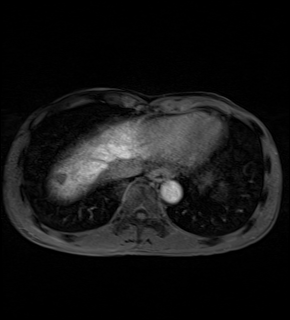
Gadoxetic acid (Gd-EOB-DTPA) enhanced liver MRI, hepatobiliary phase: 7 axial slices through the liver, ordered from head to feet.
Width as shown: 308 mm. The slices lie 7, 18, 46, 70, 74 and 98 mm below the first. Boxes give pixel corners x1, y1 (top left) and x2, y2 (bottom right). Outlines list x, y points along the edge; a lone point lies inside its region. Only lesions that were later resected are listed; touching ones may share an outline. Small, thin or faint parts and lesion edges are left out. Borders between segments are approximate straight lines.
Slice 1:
Shows segments II, IV and VIII. Lesion 1 at x1=53 y1=172 x2=66 y2=184, located in segment VIII, 16 mm across on this slice, hypointense to the surrounding liver.
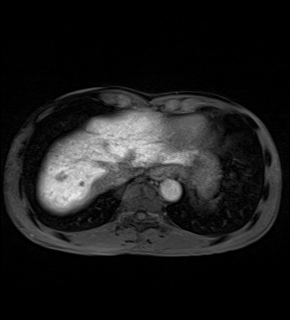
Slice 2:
Shows segments II, IV, VII and VIII. Lesion 1 at x1=54 y1=170 x2=67 y2=181, located in segment VIII, 14 mm across on this slice, hypointense relative to the liver.
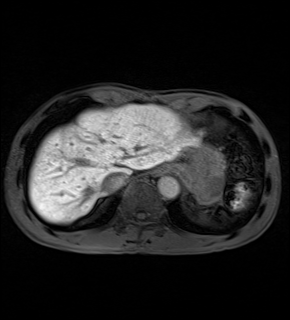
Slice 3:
Shows segments I, II, IV, VII and VIII.
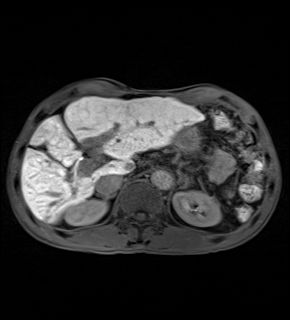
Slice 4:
Shows segments I, III, IV, VII and VIII. Lesion 2 at x1=122 y1=161 x2=135 y2=170, lying in segment I, measuring 15 mm on this slice, hypointense relative to the liver.
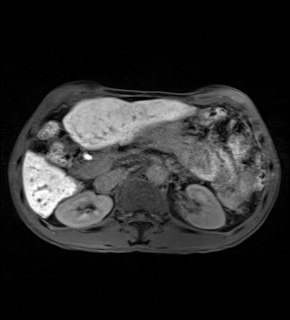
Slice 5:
Shows segments III, V and VI.
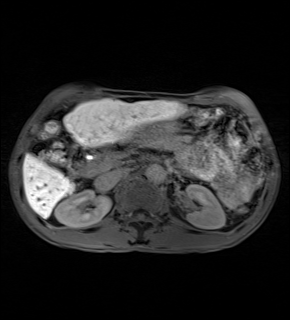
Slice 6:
Shows segments III, V and VI.
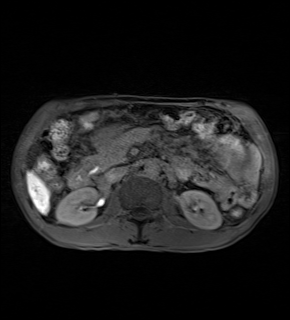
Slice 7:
Shows the liver.
Overall: lesion 1 in segment VIII, up to 16 mm across; lesion 2 in segment I, up to 15 mm across; later resected.